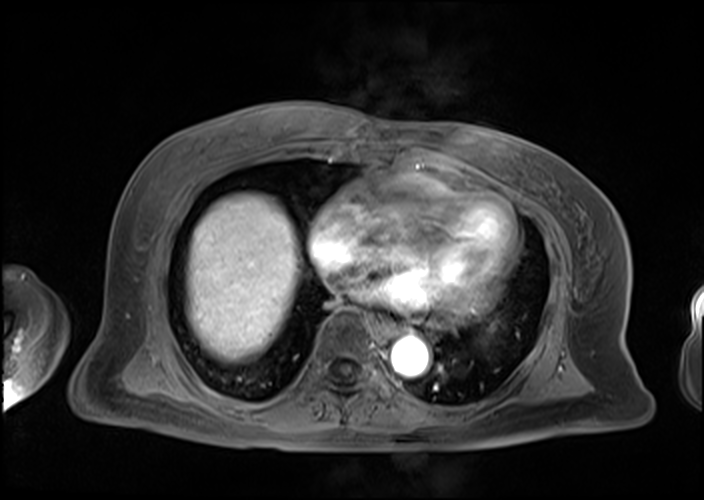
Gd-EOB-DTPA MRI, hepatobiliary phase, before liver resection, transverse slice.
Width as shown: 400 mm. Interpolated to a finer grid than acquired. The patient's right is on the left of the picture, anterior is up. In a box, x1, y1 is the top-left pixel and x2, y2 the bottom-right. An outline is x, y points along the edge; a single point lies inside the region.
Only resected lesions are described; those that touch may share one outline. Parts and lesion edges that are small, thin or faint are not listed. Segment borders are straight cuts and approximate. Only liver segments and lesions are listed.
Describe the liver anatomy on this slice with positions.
Couinaud segment IV lies at outline 244,196 253,196 269,202 271,207 277,210 277,213 284,220 287,220 291,230 293,247 216,211 218,204 232,198 243,198. Couinaud segment VII: outline 290,276 291,289 279,321 257,351 241,357 226,357 208,347 194,331 190,315 192,302. Couinaud segment VIII: outline 212,210 293,248 293,275 192,301 194,242.